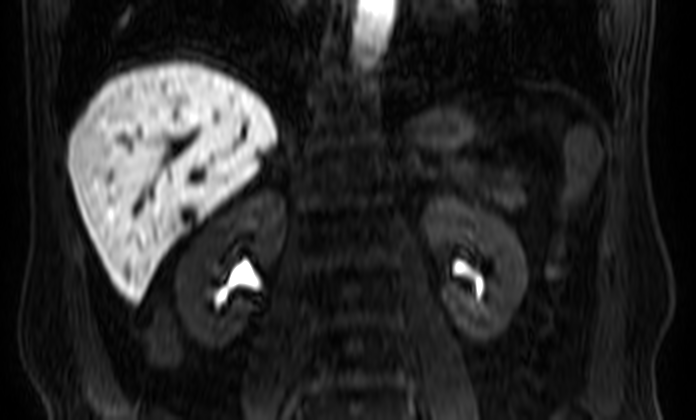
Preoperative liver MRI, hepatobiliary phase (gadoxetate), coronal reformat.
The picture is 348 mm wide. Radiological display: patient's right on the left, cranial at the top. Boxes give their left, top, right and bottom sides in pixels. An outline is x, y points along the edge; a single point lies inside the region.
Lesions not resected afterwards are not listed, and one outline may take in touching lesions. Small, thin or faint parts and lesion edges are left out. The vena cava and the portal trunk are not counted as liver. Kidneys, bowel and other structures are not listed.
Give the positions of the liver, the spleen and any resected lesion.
The liver occupies outline (147, 64) (198, 64) (246, 80) (239, 86) (252, 88) (273, 109) (277, 142) (259, 157) (248, 187) (227, 195) (216, 211) (171, 241) (143, 298) (131, 307) (114, 290) (90, 242) (68, 170) (68, 145) (98, 89). The spleen is seen at outline (577, 128) (589, 129) (601, 154) (597, 157) (597, 170) (591, 173) (593, 178) (582, 191) (571, 193) (581, 198) (569, 199) (568, 189) (576, 181) (572, 175) (564, 174) (568, 166) (564, 162) (568, 145) (562, 141) (572, 136).
This slice passes through no resected lesion.